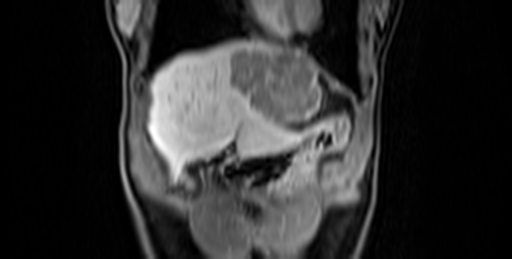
Gd-EOB-DTPA MRI, hepatobiliary phase, before liver resection, coronal reformatted image.
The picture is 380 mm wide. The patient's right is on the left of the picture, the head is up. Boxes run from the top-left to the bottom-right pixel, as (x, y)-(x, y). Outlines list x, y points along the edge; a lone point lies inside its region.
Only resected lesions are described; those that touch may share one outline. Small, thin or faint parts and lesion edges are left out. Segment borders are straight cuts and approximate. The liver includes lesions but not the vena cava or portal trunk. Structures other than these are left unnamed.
The liver occupies outline (227, 40) (307, 45) (301, 51) (311, 57) (317, 69) (315, 83) (321, 104) (307, 120) (285, 122) (287, 130) (301, 136) (276, 153) (256, 153) (254, 157) (241, 153) (236, 129) (220, 149) (190, 153) (173, 165) (150, 132) (152, 82) (174, 57) (202, 53). The hepatic lesion occupies outline (267, 40) (274, 40) (277, 45) (307, 45) (300, 48) (297, 55) (311, 61) (321, 94) (319, 108) (307, 120) (266, 120) (262, 112) (250, 108) (248, 96) (241, 96) (232, 87) (232, 49) (260, 49), in segment II, partly also segment III, measuring 78 mm on this slice, hypointense to the surrounding liver.